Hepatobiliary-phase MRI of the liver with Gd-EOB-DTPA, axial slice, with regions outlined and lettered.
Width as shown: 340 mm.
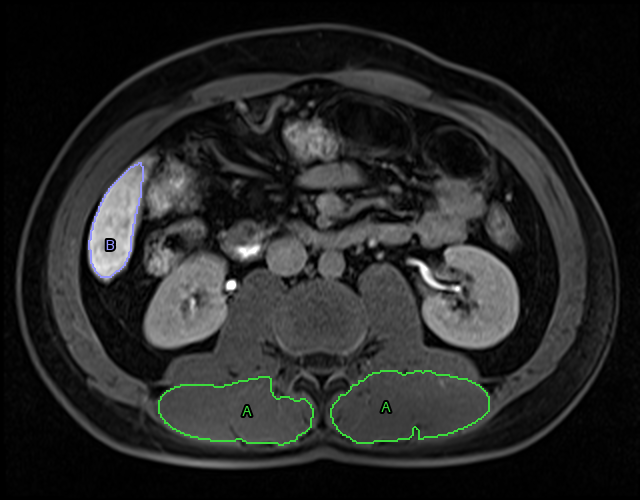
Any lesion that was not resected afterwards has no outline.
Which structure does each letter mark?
A: paraspinal musculature
B: liver